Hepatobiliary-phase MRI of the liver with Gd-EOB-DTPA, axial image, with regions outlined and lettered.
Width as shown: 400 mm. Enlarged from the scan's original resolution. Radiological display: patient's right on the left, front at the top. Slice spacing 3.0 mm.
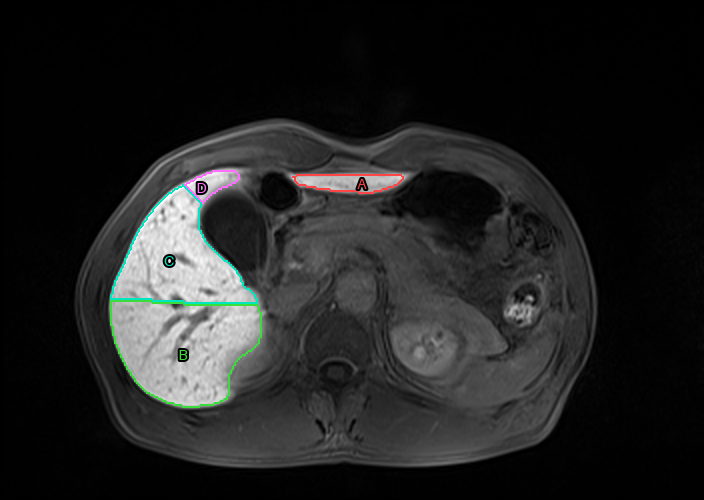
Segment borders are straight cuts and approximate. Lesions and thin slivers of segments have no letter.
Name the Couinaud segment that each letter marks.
A: segment III (left lateral section, inferior)
B: segment VI (right posterior section, inferior)
C: segment V (right anterior section, inferior)
D: segment IV (left medial section)